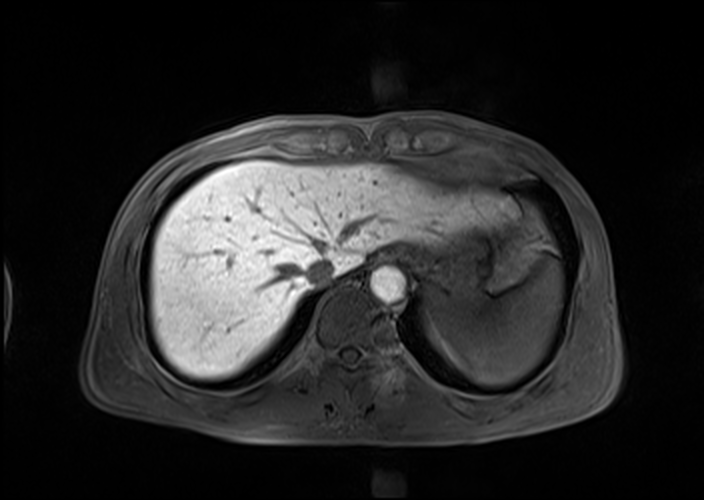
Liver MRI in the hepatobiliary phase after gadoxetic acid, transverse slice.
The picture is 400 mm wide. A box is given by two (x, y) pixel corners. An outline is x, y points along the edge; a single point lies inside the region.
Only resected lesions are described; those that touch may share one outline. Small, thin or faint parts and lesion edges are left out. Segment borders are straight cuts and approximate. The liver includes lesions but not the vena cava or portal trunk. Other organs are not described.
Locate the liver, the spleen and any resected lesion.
Liver: outline (246, 158) (348, 168) (393, 164) (444, 190) (503, 192) (515, 198) (521, 217) (501, 227) (466, 227) (439, 245) (384, 243) (339, 277) (332, 277) (329, 261) (314, 263) (305, 270) (307, 287) (271, 343) (237, 371) (200, 379) (180, 371) (158, 341) (150, 283) (152, 240) (168, 206) (190, 184). The spleen occupies outline (548, 264) (561, 270) (563, 291) (551, 335) (539, 357) (511, 377) (488, 379) (476, 375) (458, 349) (456, 330) (476, 340) (495, 338) (510, 309) (514, 292) (537, 280) (540, 270).